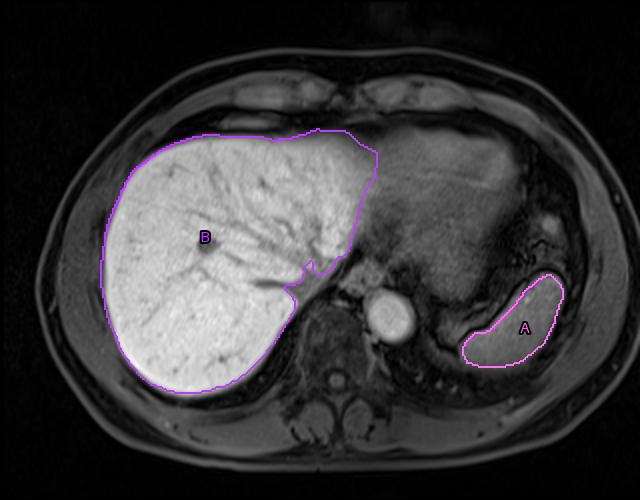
Liver MRI in the hepatobiliary phase after gadoxetic acid, transverse slice, with lettered outlines.
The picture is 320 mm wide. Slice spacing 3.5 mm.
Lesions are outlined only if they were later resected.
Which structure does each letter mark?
A: spleen
B: liver